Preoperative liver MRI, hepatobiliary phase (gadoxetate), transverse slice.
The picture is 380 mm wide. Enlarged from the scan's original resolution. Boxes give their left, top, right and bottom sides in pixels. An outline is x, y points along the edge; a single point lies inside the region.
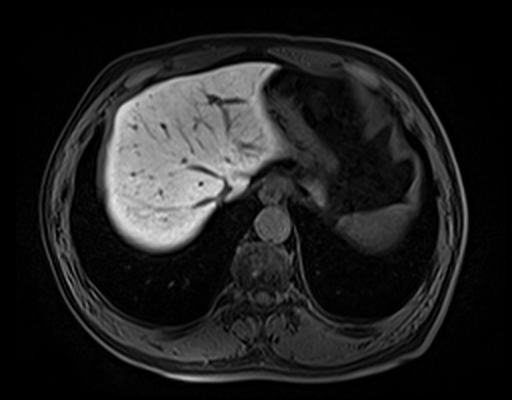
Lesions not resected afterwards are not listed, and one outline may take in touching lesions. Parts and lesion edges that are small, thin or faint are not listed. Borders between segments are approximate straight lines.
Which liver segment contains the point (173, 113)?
Segment IV.
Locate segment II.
Outline (244, 62) (277, 64) (263, 80) (259, 95) (263, 111) (277, 132) (283, 149) (275, 157) (264, 161) (253, 173) (230, 173) (224, 179) (196, 74).
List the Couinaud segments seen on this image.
Segments I, II, IV, VII and VIII.